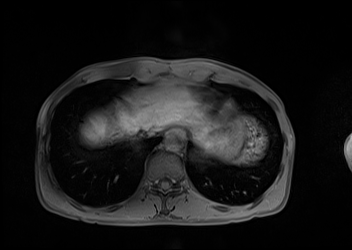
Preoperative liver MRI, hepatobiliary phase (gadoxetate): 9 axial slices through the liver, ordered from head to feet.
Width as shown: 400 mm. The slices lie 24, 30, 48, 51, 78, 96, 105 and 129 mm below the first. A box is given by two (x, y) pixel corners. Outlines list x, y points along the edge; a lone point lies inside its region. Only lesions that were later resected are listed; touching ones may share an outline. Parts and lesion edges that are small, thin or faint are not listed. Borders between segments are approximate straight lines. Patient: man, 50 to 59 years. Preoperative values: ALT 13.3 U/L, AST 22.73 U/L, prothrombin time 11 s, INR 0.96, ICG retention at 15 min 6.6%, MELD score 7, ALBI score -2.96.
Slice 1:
Cuts S2, S4 and S8.
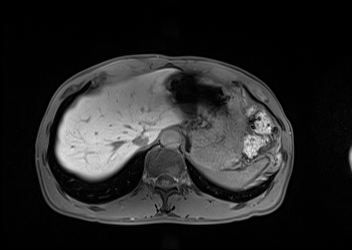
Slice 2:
Cuts S1, S2, S4, S7 and S8.
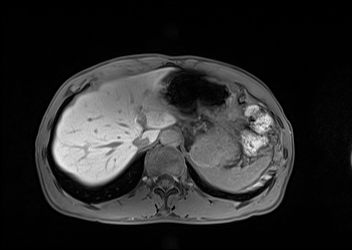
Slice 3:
Cuts S1, S2, S4, S7 and S8.
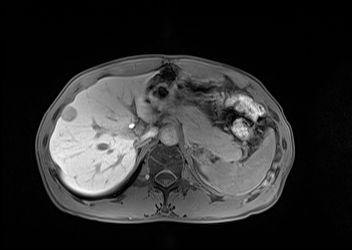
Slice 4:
Cuts S1, S3, S4, S7 and S8. Lesion at (62, 106)-(77, 122), in S8, measuring 20 mm on this slice, darker than the surrounding parenchyma.
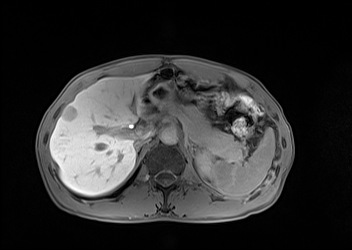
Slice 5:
Cuts S3, S4, S5 and S6. Lesion at (62, 105)-(77, 122), in S5, measuring 21 mm on this slice, hypointense relative to the liver.
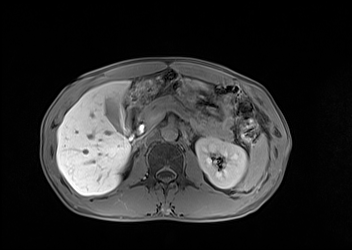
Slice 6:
Cuts S4, S5 and S6.
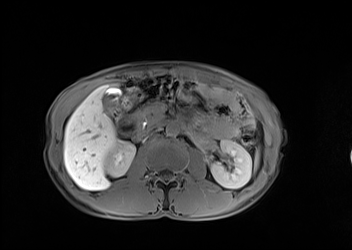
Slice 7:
Cuts S5 and S6.
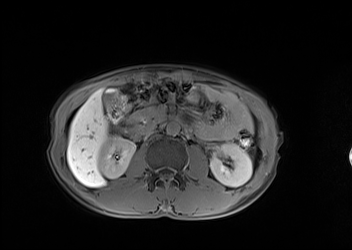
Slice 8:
Cuts S5 and S6.
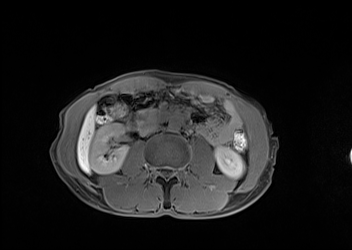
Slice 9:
Cuts the liver.
Overall: lesion in S5 and S8, up to 21 mm across; later resected. Pathology result on record: hepatocellular carcinoma. Non-tumoral liver on pathology: fibrosis or cirrhosis.
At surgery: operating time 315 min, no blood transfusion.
Outcome: no grade B/C post-hepatectomy liver failure.